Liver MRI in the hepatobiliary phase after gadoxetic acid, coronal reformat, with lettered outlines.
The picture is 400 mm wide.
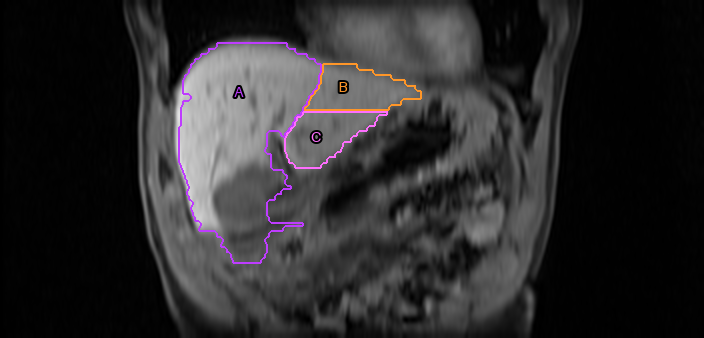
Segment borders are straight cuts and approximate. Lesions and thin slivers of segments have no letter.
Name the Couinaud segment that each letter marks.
A: segment IV
B: segment II
C: segment III